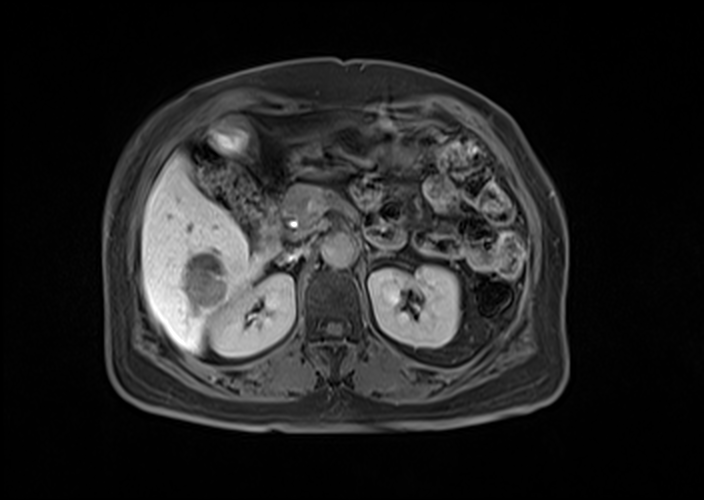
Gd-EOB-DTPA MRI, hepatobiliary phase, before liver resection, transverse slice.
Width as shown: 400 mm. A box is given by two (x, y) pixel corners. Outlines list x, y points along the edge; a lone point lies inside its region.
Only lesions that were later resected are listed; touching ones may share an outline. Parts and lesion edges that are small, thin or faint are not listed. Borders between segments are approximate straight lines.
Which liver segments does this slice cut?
Segments V and VI.
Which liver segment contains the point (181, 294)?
Segment VI (right posterior section, inferior).
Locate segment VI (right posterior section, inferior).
Outline (202, 258) (259, 258) (261, 269) (205, 318) (201, 349) (199, 353) (192, 353) (180, 349) (148, 309) (142, 287) (142, 260).
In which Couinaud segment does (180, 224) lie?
Segment V (right anterior section, inferior).